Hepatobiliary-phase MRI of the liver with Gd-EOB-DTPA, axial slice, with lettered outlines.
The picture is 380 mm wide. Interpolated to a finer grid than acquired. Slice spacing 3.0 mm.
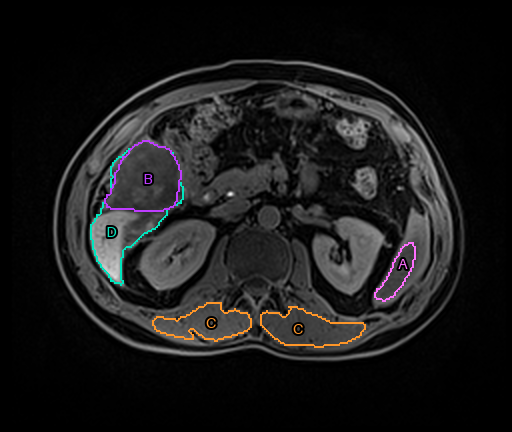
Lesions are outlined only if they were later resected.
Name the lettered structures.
A: spleen
B: liver lesion (later resected)
C: back muscle group (paraspinal)
D: liver